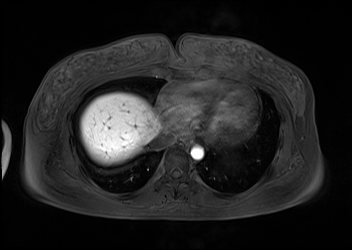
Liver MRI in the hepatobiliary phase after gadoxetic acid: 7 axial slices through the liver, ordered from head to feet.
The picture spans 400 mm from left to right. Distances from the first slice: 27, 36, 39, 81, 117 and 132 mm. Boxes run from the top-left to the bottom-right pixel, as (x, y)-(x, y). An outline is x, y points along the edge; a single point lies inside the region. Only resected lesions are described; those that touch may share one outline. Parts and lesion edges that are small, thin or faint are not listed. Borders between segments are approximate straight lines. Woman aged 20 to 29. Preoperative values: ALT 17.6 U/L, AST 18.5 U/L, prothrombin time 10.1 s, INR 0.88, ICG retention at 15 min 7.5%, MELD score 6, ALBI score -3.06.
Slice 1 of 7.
Cuts segments IV, VII and VIII.
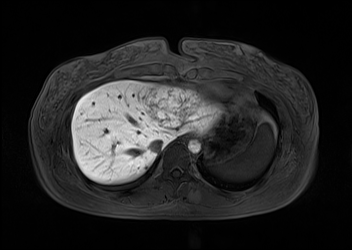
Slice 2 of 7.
Cuts segments I, II, IV, VII and VIII. Focal liver lesion at (147, 85)-(196, 129), located in segment II with extension into segment IV, 60 mm across on this slice.
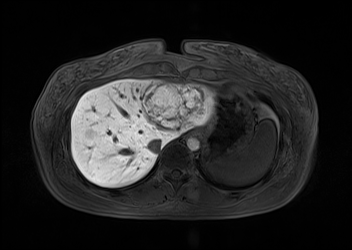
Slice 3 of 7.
Cuts segments I, II, IV, VII and VIII. Focal liver lesion at (143, 84)-(214, 130), in segment II with extension into segment IV, longest diameter 82 mm here.
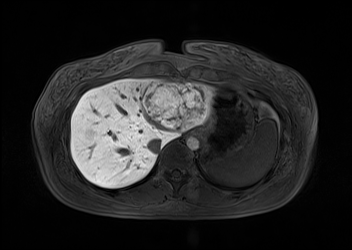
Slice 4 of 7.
Cuts segments I, II, IV, VII and VIII. Focal liver lesion at (143, 83)-(211, 130), in segment II with extension into segment IV, longest diameter 80 mm here.
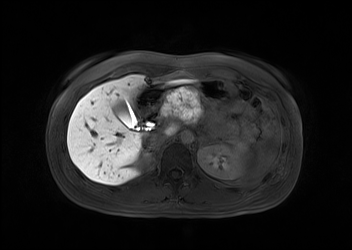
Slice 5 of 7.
Cuts the liver. Focal liver lesion at (159, 86)-(203, 124), 51 mm across on this slice.
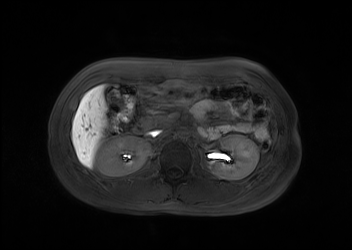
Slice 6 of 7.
Cuts segments V and VI.
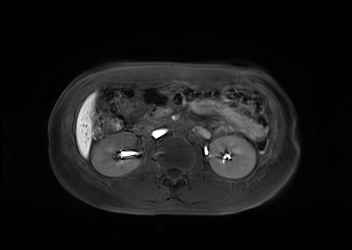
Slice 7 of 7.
Cuts the liver.
Overall: focal liver lesion, up to 82 mm across; later resected. Pathology result on record: focal nodular hyperplasia.
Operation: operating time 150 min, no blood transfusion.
Outcome: no grade B/C post-hepatectomy liver failure.